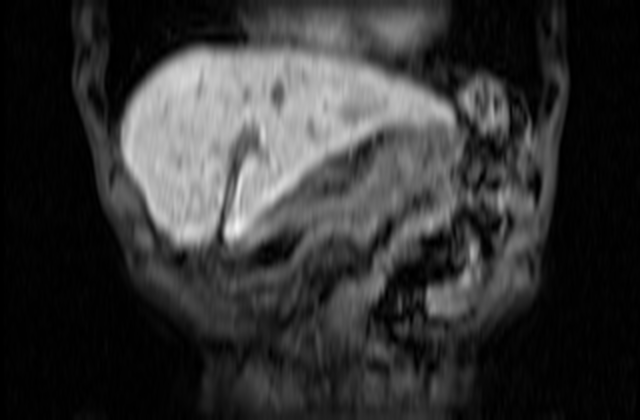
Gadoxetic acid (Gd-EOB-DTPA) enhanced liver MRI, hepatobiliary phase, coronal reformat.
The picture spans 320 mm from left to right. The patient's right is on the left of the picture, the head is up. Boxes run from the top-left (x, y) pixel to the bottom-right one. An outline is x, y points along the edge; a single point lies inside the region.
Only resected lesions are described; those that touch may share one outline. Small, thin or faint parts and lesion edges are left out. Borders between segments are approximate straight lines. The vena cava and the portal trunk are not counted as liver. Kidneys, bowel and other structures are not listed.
The liver is seen at (118, 42) to (457, 251).
No lesion that was later resected is cut by this slice.